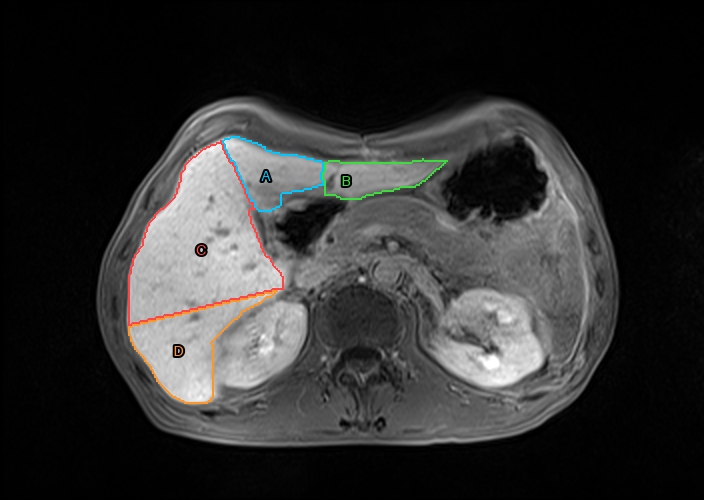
Liver MRI in the hepatobiliary phase after gadoxetic acid, axial image, with regions outlined and lettered.
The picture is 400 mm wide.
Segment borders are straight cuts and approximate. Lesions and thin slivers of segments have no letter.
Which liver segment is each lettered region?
A: Couinaud segment IV
B: Couinaud segment III
C: Couinaud segment V
D: Couinaud segment VI